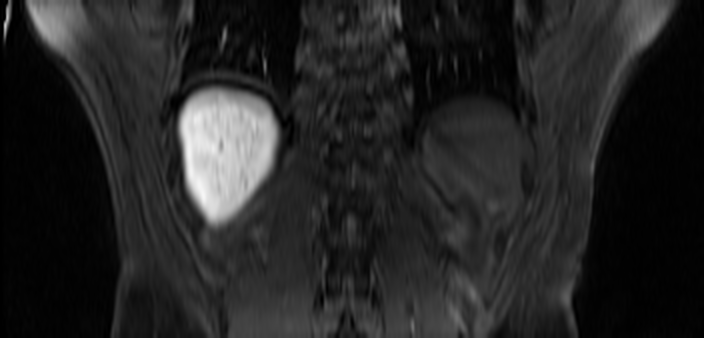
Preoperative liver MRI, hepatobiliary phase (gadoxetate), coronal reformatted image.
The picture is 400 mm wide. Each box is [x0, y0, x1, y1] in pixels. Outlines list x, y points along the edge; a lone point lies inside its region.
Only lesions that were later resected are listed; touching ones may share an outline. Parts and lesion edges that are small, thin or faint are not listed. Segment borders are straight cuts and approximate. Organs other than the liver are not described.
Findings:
- S6: (221, 184)
- S7: (224, 118)
No lesion that was later resected is cut by this slice.